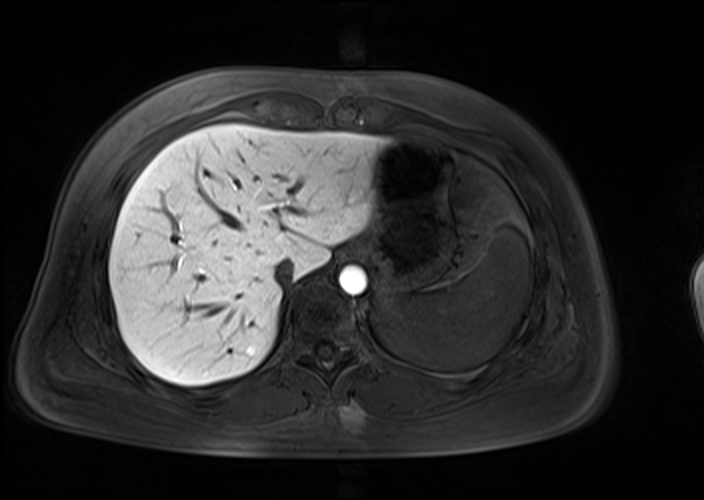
Gadoxetic acid (Gd-EOB-DTPA) enhanced liver MRI, hepatobiliary phase, axial image.
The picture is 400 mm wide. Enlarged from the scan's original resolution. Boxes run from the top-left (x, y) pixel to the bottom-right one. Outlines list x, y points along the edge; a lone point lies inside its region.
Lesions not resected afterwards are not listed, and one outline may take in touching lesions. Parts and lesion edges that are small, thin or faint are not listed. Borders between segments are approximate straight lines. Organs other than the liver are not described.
Segment I (caudate lobe): outline 286,234 297,234 327,246 329,259 294,281 294,264 280,255 280,240. Segment II (left lateral section, superior) is seen at outline 266,130 343,132 391,138 391,143 382,145 373,156 371,207 367,221 359,231 333,245 322,245 297,233 288,233. Segment IV (left medial section) lies at outline 218,124 265,128 287,230 279,240 279,249 160,153 164,146 169,146 182,134. Segment VII (right posterior section, superior) is seen at outline 270,276 281,290 275,314 275,335 267,353 251,369 239,375 197,385 176,383 150,371 124,341 118,314. Segment VIII (right anterior section, superior) lies at outline 156,154 161,154 279,250 281,259 275,264 273,275 127,313 116,311 108,266 118,216 138,176.
This slice passes through no resected lesion.